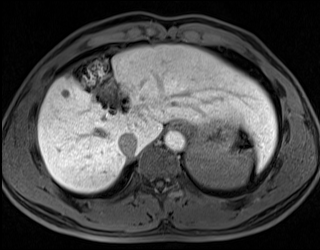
Gadoxetic acid (Gd-EOB-DTPA) enhanced liver MRI, hepatobiliary phase, axial image.
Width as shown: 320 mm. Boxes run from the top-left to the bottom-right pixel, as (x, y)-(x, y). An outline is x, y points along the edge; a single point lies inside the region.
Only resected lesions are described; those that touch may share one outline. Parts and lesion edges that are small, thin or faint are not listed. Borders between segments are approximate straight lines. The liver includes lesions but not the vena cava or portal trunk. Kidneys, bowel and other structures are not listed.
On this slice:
- Liver: outline (163, 44) (203, 51) (261, 89) (275, 121) (274, 145) (265, 164) (259, 168) (259, 147) (242, 123) (173, 118) (137, 153) (132, 133) (118, 138) (124, 163) (106, 187) (82, 192) (61, 184) (49, 171) (38, 139) (41, 107) (52, 84) (69, 74) (104, 110) (124, 115) (129, 98) (115, 78) (113, 57)
- Spleen: outline (247, 150) (252, 151) (249, 171) (247, 172) (245, 179) (241, 183) (232, 185) (231, 187) (210, 186) (199, 180) (187, 166) (189, 161) (207, 163) (217, 160) (226, 160) (238, 156)
- Liver lesion 1: outline (63, 89) (67, 89) (69, 91) (69, 93) (70, 94) (69, 95) (69, 96) (67, 98) (65, 98) (64, 97) (63, 97) (61, 95) (61, 94) (60, 93) (60, 91) (61, 90) (62, 90); located in segment VIII; longest diameter 11 mm here; hypointense relative to the liver
- Liver lesion 2: outline (65, 74) (69, 74) (70, 75) (70, 78) (69, 79) (67, 79) (66, 78) (65, 78) (64, 77) (64, 75); measuring 8 mm on this slice; darker than the surrounding parenchyma